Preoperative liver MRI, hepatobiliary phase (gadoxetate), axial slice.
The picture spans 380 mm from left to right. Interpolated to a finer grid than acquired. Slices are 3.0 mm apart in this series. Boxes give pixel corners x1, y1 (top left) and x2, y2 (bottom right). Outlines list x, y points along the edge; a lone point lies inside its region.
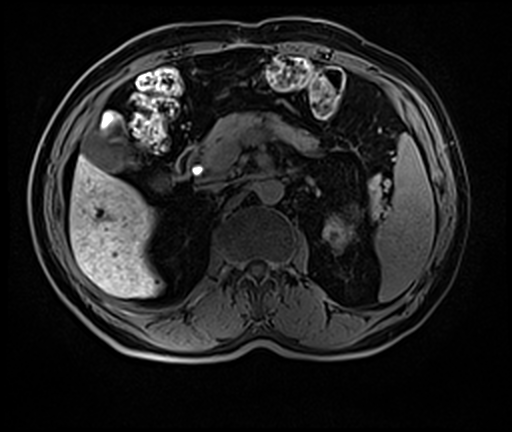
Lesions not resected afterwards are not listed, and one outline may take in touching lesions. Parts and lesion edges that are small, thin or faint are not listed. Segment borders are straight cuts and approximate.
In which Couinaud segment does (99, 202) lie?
Segment V.
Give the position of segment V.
Outline 80,156 108,176 133,188 149,208 151,221 72,235 70,200 74,172.
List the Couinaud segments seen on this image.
Segments V and VI.
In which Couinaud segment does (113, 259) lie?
Segment VI.